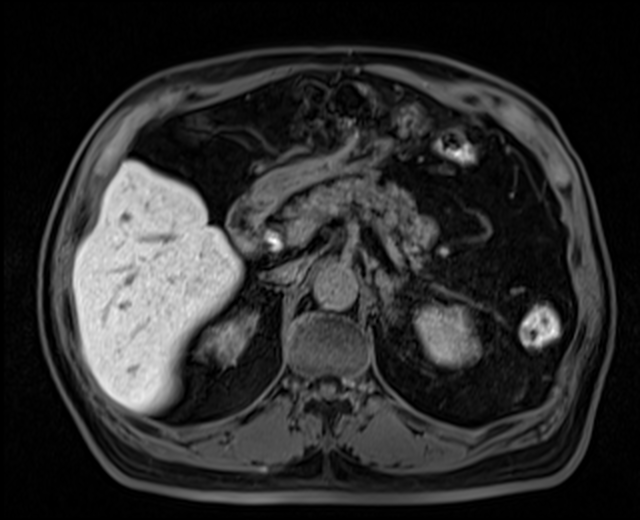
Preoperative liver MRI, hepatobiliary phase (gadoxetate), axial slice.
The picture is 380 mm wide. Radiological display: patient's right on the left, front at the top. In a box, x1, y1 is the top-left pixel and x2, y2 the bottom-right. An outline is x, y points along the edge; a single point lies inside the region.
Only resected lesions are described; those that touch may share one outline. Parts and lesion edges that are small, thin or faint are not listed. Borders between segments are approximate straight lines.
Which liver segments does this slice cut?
Segments IV, V and VI.
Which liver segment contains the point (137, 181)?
Segment IV.